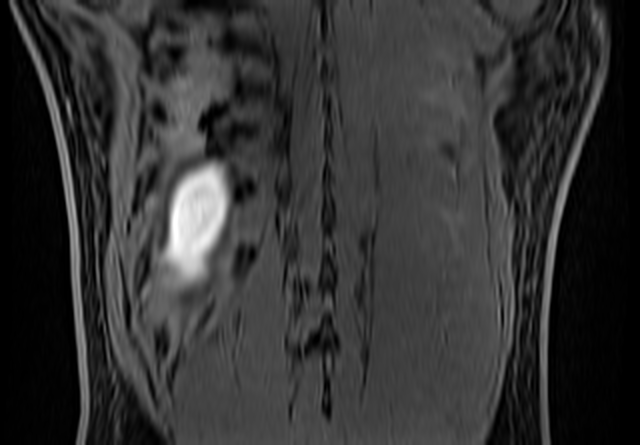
Gd-EOB-DTPA MRI, hepatobiliary phase, before liver resection, coronal reformatted image.
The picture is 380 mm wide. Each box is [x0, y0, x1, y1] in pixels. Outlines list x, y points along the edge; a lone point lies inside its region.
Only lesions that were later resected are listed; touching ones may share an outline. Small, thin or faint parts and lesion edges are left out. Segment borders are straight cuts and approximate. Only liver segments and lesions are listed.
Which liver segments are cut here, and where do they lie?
Couinaud segment VI lies at outline 175,202 225,202 223,221 211,246 203,254 201,271 196,277 171,277 166,271 170,266 166,254 172,246 170,228. Couinaud segment VII is seen at outline 207,167 219,173 225,201 176,201 182,183 197,172 204,172.
This slice passes through no resected lesion.